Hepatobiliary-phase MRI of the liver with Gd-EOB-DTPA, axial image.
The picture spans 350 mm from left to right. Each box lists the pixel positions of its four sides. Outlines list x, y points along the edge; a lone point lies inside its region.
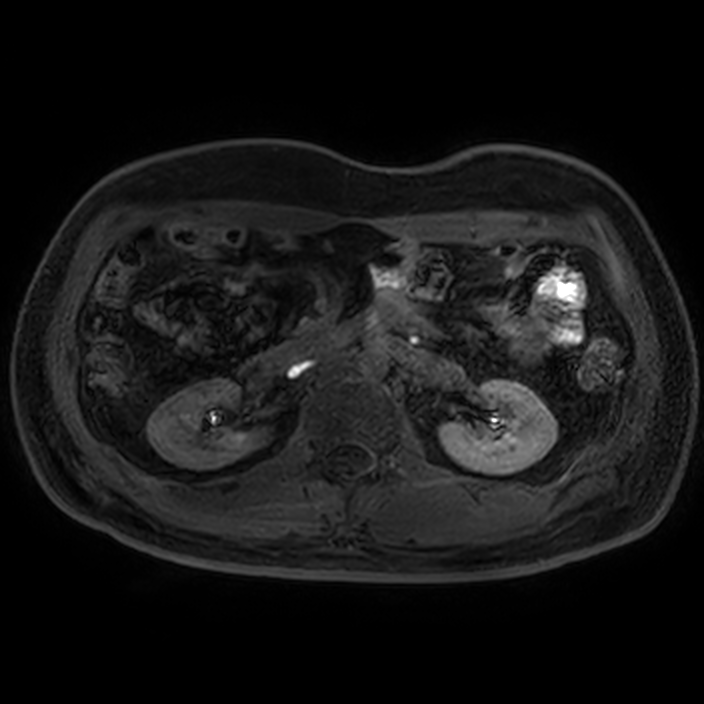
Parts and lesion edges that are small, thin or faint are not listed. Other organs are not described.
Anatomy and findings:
- Right paraspinal muscle group (erector spinae): outline (294, 478) (311, 478) (341, 490) (341, 517) (333, 520) (331, 533) (230, 533) (178, 519) (156, 503) (162, 488) (170, 492) (176, 486) (190, 492) (215, 488) (231, 498) (250, 482) (287, 482)
- Left paraspinal muscle group (erector spinae): outline (414, 480) (461, 484) (476, 504) (480, 492) (488, 488) (525, 488) (535, 500) (535, 519) (463, 543) (413, 539) (392, 543) (380, 539) (369, 523) (354, 523) (352, 498) (360, 490) (391, 488) (397, 494) (404, 482)